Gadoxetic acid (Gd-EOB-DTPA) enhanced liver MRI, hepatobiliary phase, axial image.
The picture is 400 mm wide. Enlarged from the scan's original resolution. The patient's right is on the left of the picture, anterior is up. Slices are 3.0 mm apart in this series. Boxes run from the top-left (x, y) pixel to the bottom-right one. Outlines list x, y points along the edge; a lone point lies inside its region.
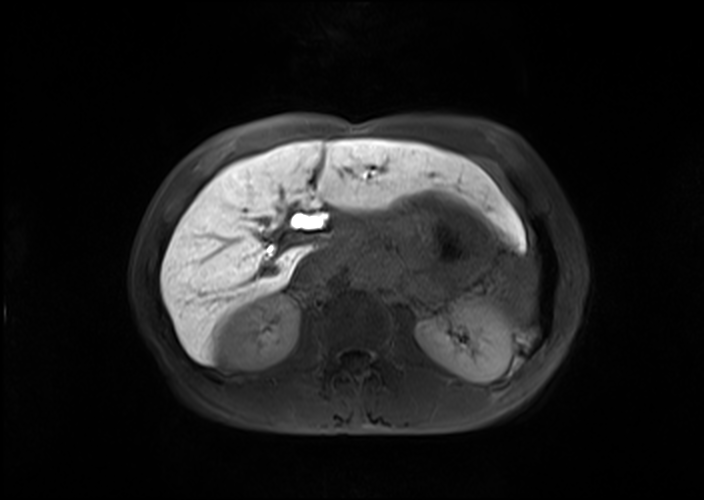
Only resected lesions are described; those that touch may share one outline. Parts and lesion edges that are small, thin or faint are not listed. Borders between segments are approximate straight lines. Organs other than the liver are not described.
{"Couinaud segment III": "(359, 173)", "Couinaud segment IV": "(290, 165)", "Couinaud segment V": "(234, 213)", "Couinaud segment VI": "(200, 289)"}
This slice passes through no resected lesion.